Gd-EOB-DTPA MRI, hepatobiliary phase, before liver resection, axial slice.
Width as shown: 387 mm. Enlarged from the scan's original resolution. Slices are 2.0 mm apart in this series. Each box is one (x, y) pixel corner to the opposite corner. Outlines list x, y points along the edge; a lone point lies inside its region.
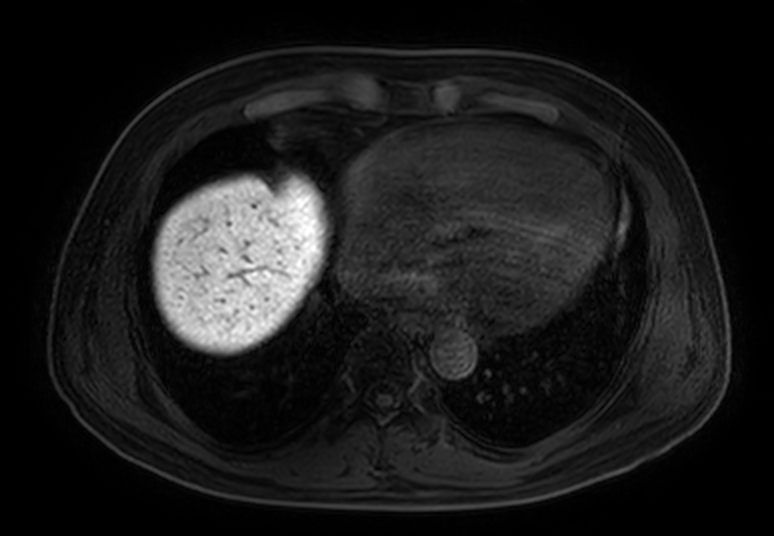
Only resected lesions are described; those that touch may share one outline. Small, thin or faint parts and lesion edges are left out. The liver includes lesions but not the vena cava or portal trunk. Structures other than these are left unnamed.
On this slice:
- Liver: (152, 166) to (335, 351)
This slice passes through no resected lesion.